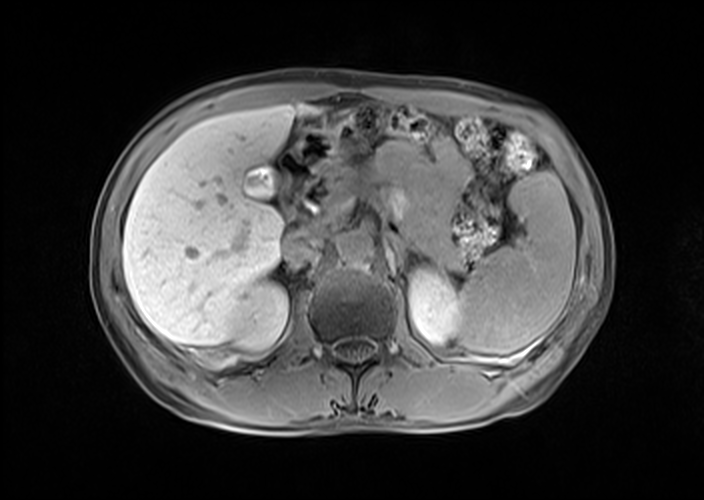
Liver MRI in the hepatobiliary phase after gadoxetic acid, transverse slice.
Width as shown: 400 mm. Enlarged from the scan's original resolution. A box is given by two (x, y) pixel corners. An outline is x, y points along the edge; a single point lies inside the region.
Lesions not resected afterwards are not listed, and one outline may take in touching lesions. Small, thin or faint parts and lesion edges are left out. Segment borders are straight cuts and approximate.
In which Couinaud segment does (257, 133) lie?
Segment IV.
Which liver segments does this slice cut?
Segments III, IV, V and VI.
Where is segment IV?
Outline (280, 104) (293, 108) (293, 123) (287, 139) (273, 157) (260, 157) (249, 165) (192, 129) (208, 118) (241, 114) (248, 108) (277, 108).
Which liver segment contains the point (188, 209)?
Segment V.